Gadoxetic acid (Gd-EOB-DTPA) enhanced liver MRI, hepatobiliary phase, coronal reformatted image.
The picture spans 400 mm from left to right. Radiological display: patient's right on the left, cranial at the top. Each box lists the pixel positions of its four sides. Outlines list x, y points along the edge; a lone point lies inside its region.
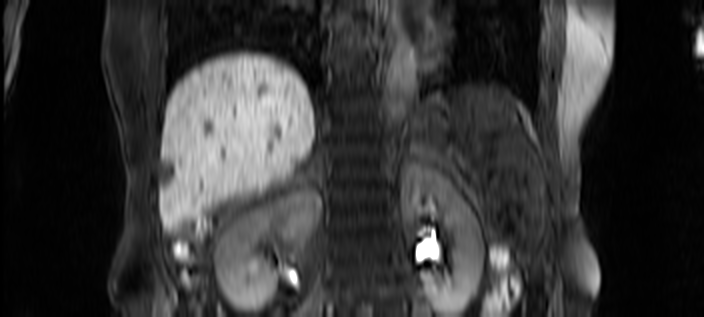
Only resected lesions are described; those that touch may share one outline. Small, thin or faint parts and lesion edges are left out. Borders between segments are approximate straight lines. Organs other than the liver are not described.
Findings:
- S6: left=158, top=127, right=313, bottom=231
- S7: left=164, top=53, right=313, bottom=126
- Hepatic lesion: left=158, top=159, right=175, bottom=189; lying in S6; longest diameter 18 mm here; hypointense to the surrounding liver